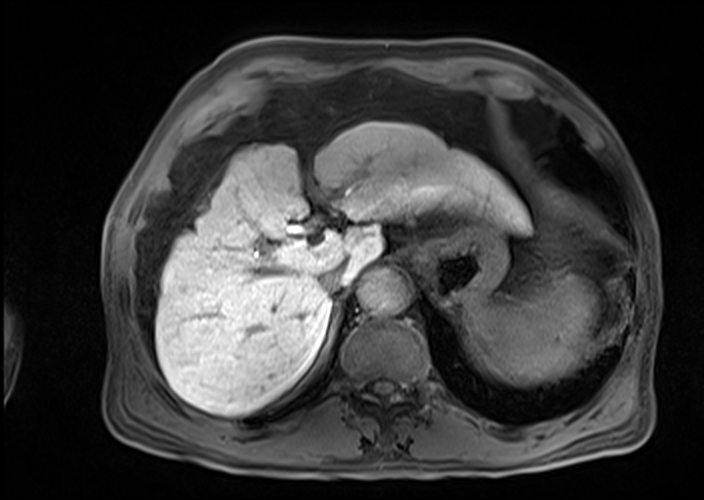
Preoperative liver MRI, hepatobiliary phase (gadoxetate), transverse slice.
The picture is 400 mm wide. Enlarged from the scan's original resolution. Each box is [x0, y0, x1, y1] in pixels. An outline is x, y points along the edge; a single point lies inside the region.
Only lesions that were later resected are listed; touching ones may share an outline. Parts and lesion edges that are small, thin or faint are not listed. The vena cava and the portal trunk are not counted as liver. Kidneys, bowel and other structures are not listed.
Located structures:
- Liver: [156, 146, 383, 415] and [314, 122, 531, 235]
- Spleen: [474, 280, 589, 377]
This slice passes through no resected lesion.